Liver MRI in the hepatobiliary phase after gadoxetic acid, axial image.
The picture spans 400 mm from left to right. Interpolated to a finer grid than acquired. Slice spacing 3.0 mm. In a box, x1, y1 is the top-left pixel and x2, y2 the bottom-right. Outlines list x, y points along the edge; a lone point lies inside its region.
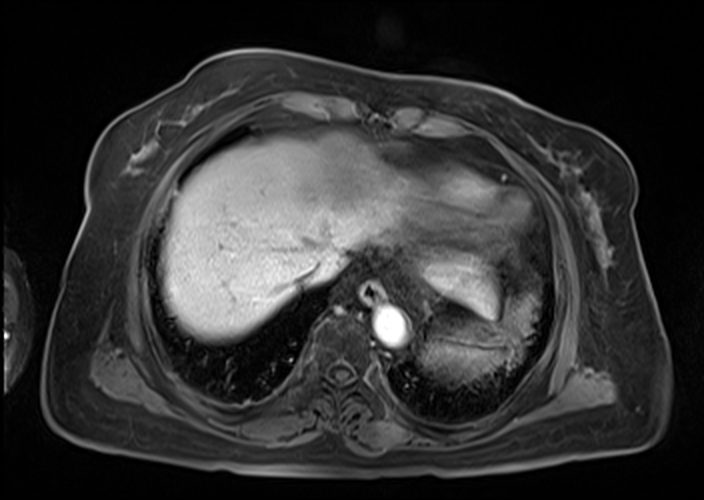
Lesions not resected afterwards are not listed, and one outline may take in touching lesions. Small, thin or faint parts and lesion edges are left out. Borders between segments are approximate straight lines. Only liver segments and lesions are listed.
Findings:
- Segment I: outline 330,252 337,252 340,256 347,256 347,265 341,271 338,271 331,279 328,279 323,283 318,283 317,285 306,285 306,278 309,278 320,267 320,258 324,254 329,254
- Segment II: x1=328 y1=132 x2=409 y2=253 and x1=424 y1=262 x2=497 y2=319
- Segment IV: outline 326,132 329,132 327,253 210,163 218,154 240,144 263,144 276,136 307,138
- Segment VII: x1=166 y1=286 x2=295 y2=337
- Segment VIII: outline 208,162 325,252 313,269 296,277 291,285 166,285 166,238 174,219 174,206 190,180
- Lesion: x1=310 y1=134 x2=369 y2=209; lying in segment II, extending into segment IV; measuring 44 mm on this slice